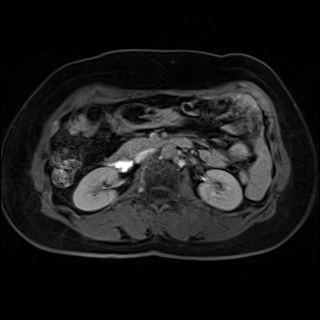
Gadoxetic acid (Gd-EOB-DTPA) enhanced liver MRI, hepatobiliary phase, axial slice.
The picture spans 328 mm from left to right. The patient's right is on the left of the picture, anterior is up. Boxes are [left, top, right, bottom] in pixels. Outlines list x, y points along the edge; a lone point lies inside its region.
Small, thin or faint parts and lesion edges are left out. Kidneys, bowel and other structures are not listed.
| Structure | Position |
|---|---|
| right paraspinal muscle group | [78, 204, 151, 239] |
| left paraspinal muscle group | [159, 209, 241, 241] |